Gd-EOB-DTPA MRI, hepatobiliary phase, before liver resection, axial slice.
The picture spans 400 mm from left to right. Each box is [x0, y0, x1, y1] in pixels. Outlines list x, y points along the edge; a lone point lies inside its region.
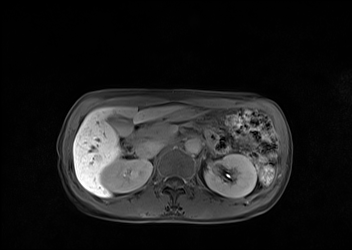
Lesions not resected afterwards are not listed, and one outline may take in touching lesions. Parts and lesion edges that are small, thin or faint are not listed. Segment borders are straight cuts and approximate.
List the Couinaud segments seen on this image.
Couinaud segments III, IV, V and VI.
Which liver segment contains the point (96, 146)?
Couinaud segment V.
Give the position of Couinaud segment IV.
Outline 104,107 136,107 137,111 132,117 129,118 118,113 114,113 110,116.
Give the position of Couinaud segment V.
Outline 97,108 103,108 108,113 109,116 106,117 106,122 114,130 118,138 118,153 113,159 113,161 99,173 99,178 82,184 75,173 73,144 83,121.